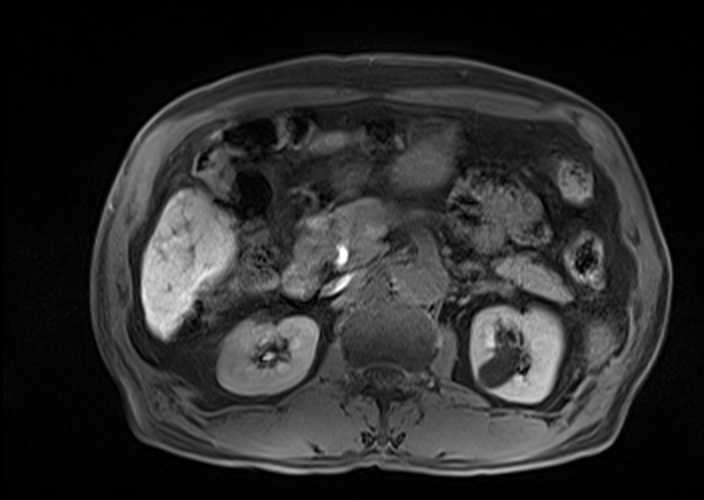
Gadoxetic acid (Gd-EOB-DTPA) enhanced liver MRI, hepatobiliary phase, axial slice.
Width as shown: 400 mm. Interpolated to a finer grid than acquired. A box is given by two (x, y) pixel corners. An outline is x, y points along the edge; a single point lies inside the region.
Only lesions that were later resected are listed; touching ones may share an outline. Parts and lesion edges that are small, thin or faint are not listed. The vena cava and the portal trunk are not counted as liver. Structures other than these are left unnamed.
The liver occupies (142, 192)-(233, 337). The spleen is seen at (588, 326)-(607, 353). Right paraspinal muscle group (erector spinae): (218, 396)-(377, 455). The left paraspinal muscle group (erector spinae) occupies (386, 404)-(547, 457).
No resected lesion lies on this slice.